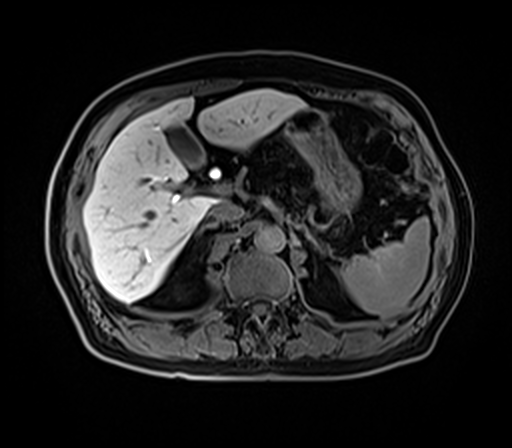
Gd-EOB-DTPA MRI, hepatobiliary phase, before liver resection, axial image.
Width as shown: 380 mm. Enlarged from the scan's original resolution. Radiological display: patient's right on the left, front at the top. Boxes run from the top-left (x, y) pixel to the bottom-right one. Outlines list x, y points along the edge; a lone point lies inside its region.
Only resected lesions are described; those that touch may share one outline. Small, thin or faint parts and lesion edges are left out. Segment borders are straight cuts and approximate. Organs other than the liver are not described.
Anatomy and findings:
- Couinaud segment III: outline 262,88 297,96 305,105 245,147 220,145 210,141 202,133 198,118 206,108 232,96
- Couinaud segment IV: outline 180,98 193,98 191,115 181,123 168,125 161,131 169,149 185,168 187,175 184,175 132,123 134,120
- Couinaud segment V: outline 128,124 133,124 185,176 181,181 167,186 171,195 176,200 189,200 196,196 209,198 211,203 205,211 84,211 104,154 114,138
- Couinaud segment VI: outline 92,210 126,214 205,213 195,224 181,249 167,264 159,283 149,293 133,301 124,301 110,293 96,275 92,248 84,225 84,212
No resected lesion lies on this slice.